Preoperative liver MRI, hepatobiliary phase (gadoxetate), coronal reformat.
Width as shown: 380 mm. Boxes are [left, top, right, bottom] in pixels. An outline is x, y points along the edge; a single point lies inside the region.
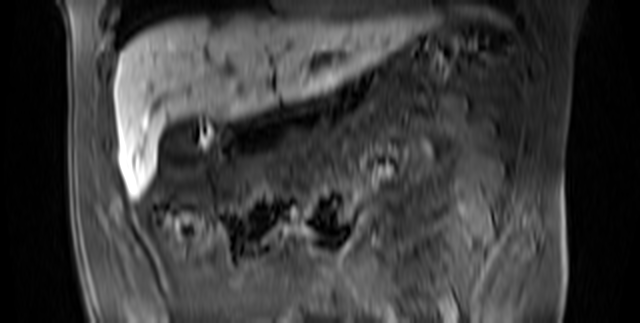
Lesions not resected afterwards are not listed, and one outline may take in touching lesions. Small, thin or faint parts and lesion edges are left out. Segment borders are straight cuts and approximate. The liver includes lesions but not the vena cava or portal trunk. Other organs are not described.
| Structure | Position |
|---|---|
| liver | outline 419,10 434,10 439,19 319,96 287,102 278,91 272,107 246,117 167,117 151,178 130,193 120,167 114,83 120,52 141,31 189,15 220,26 235,15 368,21 |
No lesion that was later resected is cut by this slice.